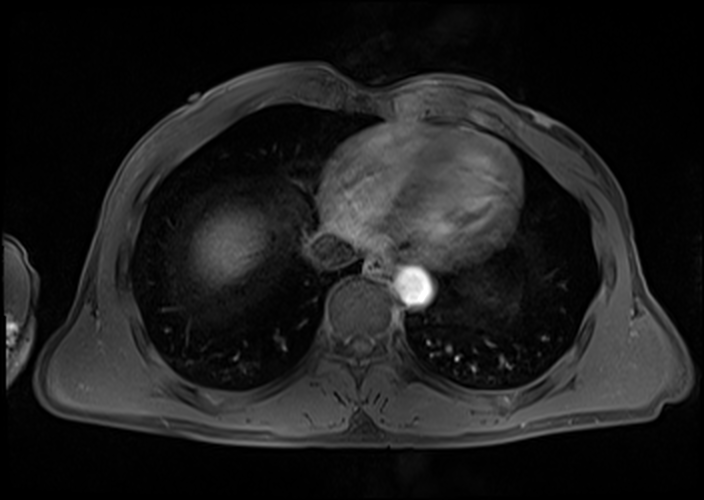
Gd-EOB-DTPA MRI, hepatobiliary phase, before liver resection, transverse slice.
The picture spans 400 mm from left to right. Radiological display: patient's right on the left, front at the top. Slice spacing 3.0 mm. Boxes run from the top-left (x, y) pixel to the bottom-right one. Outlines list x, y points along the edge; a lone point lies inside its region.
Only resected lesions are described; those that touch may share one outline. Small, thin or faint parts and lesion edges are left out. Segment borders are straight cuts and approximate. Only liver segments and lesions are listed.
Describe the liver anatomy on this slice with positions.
Segment VIII: (229, 246).